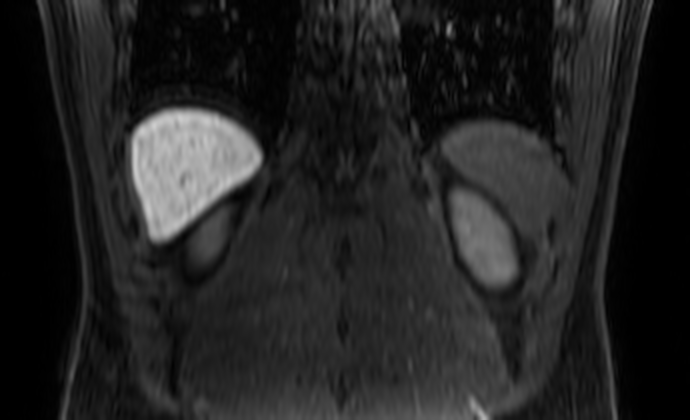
Liver MRI in the hepatobiliary phase after gadoxetic acid, coronal reconstruction from the axial series.
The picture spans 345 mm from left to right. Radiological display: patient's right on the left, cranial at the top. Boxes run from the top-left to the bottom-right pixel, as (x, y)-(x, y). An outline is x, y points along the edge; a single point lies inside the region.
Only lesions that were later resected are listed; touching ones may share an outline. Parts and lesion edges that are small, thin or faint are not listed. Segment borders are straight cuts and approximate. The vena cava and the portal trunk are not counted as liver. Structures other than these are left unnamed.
The liver occupies (132, 108)-(259, 239). The spleen lies at (448, 124)-(549, 231).
This slice passes through no resected lesion.